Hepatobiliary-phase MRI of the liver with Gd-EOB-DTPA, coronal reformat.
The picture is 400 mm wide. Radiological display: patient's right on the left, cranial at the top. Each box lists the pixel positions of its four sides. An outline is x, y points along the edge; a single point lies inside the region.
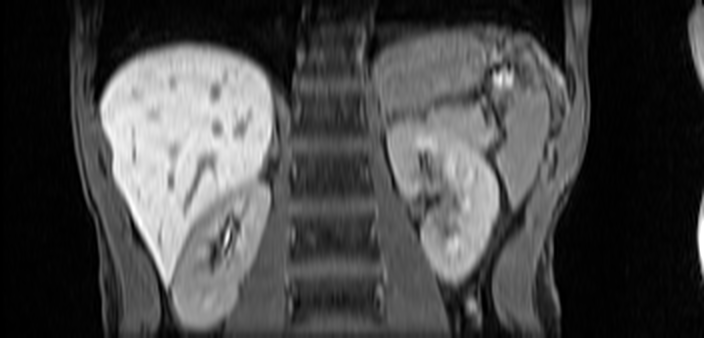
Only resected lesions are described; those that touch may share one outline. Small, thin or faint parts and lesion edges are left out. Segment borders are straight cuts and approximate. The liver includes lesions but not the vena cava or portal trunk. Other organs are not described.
The liver is seen at outline (177, 42) (200, 42) (203, 48) (221, 48) (223, 53) (238, 53) (241, 58) (254, 63) (269, 85) (271, 130) (255, 178) (246, 179) (244, 184) (219, 194) (200, 216) (195, 217) (166, 283) (152, 249) (132, 215) (132, 207) (114, 178) (114, 154) (102, 120) (102, 101) (110, 80) (125, 63) (130, 63) (139, 53) (174, 48). The spleen is seen at outline (523, 95) (545, 96) (549, 101) (549, 125) (543, 133) (529, 188) (521, 196) (519, 209) (511, 210) (504, 180) (498, 172) (498, 149) (504, 141) (506, 112) (512, 101) (520, 100).
No resected lesion lies on this slice.